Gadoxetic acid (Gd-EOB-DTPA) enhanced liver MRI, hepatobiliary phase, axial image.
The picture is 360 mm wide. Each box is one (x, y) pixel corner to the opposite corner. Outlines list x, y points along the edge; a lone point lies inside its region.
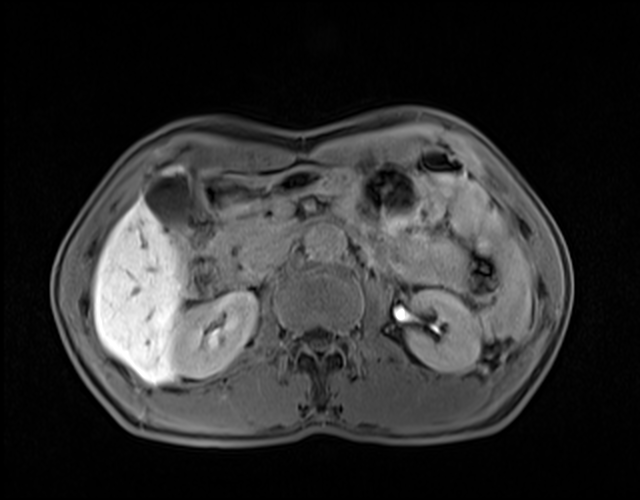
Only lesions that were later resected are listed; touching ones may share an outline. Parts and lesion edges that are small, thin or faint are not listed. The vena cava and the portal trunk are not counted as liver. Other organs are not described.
The liver lies at outline 140,196 173,240 181,266 183,295 171,342 171,363 177,375 167,385 146,385 133,369 112,359 104,351 94,323 92,280 100,252 116,222. The right paraspinal musculature lies at outline 262,366 281,366 282,384 294,376 307,376 311,386 309,403 299,408 299,417 293,423 249,429 204,429 170,421 152,407 152,396 156,392 176,396 205,394 225,388. The left paraspinal musculature is seen at outline 376,362 399,364 424,380 439,382 444,376 455,376 458,384 477,380 481,403 467,417 405,429 346,419 342,408 332,403 332,376 341,372 357,380 358,368 369,368.
This slice passes through no resected lesion.